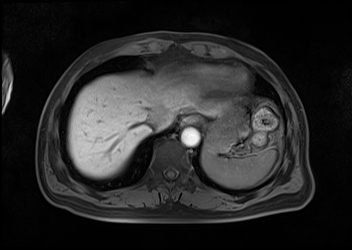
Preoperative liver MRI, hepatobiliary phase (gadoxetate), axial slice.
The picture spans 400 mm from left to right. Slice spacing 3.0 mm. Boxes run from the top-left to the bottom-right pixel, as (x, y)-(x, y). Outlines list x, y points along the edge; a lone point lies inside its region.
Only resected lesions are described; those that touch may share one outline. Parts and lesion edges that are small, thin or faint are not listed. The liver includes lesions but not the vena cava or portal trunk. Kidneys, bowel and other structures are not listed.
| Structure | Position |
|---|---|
| liver | outline (125, 74) (134, 78) (158, 76) (175, 79) (181, 87) (194, 93) (196, 104) (178, 109) (172, 119) (170, 120) (169, 116) (160, 123) (156, 122) (149, 112) (145, 123) (151, 128) (151, 132) (144, 136) (121, 166) (105, 176) (92, 176) (76, 166) (69, 151) (69, 123) (73, 107) (80, 93) (90, 83) (102, 77) and point (212, 113) |
| spleen | outline (267, 151) (274, 151) (274, 160) (269, 171) (249, 184) (225, 183) (206, 170) (204, 164) (205, 152) (222, 159) (240, 160) (261, 155) |